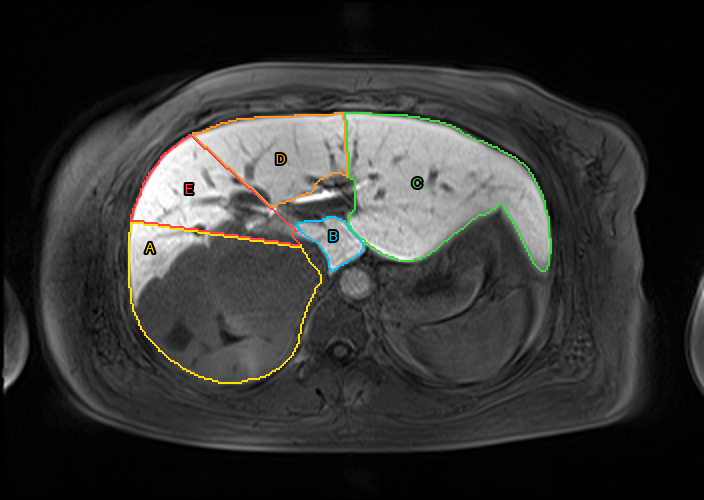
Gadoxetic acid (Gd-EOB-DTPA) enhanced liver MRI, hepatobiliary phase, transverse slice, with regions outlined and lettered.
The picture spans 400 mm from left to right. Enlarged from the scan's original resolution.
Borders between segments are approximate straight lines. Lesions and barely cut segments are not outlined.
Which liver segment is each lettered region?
A: S7
B: S1
C: S2
D: S4
E: S8